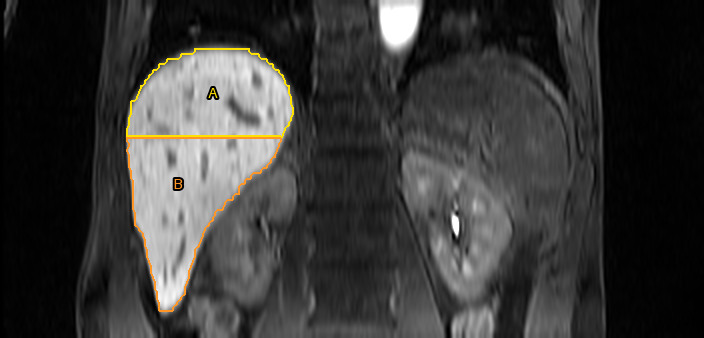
Hepatobiliary-phase MRI of the liver with Gd-EOB-DTPA, coronal reformat, with regions outlined and lettered.
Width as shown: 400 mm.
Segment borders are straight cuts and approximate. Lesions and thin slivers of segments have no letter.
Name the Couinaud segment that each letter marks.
A: segment VII
B: segment VI